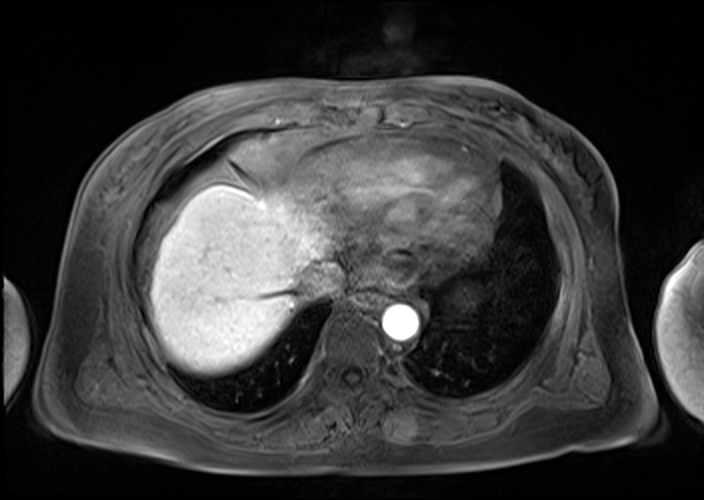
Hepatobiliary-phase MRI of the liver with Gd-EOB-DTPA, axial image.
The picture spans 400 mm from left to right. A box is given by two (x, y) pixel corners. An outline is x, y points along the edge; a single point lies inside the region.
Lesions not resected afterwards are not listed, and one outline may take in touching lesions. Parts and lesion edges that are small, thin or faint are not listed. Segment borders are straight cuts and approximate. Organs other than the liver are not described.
Findings:
- Couinaud segment II: (320, 233)
- Couinaud segment IV: (275, 225)
- Couinaud segment VII: (218, 340)
- Couinaud segment VIII: (199, 266)
No lesion that was later resected is cut by this slice.